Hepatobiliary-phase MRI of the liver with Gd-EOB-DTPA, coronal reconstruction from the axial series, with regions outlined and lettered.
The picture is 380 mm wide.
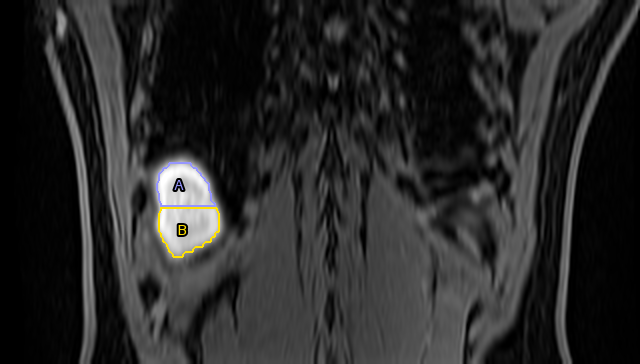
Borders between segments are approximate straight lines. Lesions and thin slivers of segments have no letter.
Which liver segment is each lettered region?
A: Couinaud segment VII
B: Couinaud segment VI